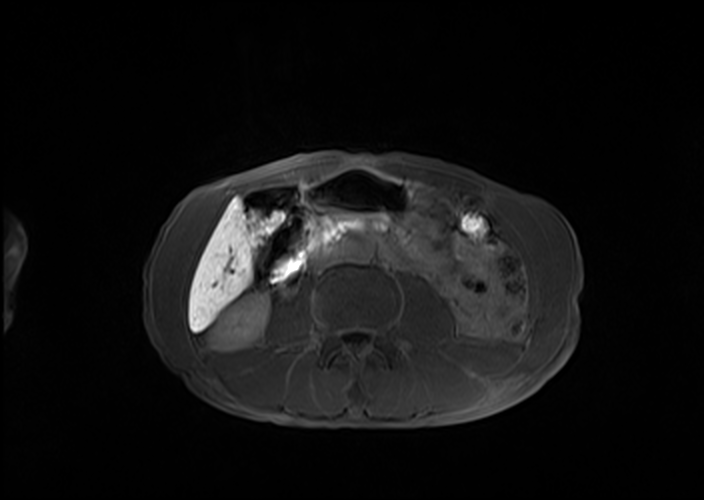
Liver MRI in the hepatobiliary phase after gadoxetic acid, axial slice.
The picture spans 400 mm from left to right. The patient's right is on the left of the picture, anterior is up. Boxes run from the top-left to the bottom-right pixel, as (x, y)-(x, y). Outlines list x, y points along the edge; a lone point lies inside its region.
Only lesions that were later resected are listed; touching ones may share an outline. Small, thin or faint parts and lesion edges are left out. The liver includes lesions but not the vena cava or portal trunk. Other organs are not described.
The liver is seen at (188, 198)-(253, 331). The right paraspinal muscle group (erector spinae) lies at (290, 383). Left paraspinal muscle group (erector spinae): (366, 352)-(483, 417).
No lesion that was later resected is cut by this slice.